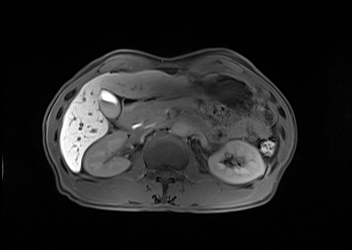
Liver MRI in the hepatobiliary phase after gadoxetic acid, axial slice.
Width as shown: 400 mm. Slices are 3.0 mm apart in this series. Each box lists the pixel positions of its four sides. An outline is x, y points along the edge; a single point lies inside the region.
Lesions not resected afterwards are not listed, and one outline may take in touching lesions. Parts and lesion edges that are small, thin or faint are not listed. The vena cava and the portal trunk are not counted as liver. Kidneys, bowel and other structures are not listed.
The liver lies at outline (143, 70) (158, 70) (169, 75) (185, 75) (189, 81) (175, 90) (146, 97) (120, 96) (110, 89) (101, 87) (97, 95) (97, 108) (107, 121) (107, 131) (84, 150) (80, 170) (73, 171) (65, 161) (60, 148) (63, 116) (72, 101) (83, 86) (97, 76) (104, 73) (135, 73). The right paraspinal muscle group (erector spinae) is seen at left=81, top=178, right=161, bottom=203. Left paraspinal muscle group (erector spinae): left=168, top=181, right=250, bottom=205.
This slice passes through no resected lesion.